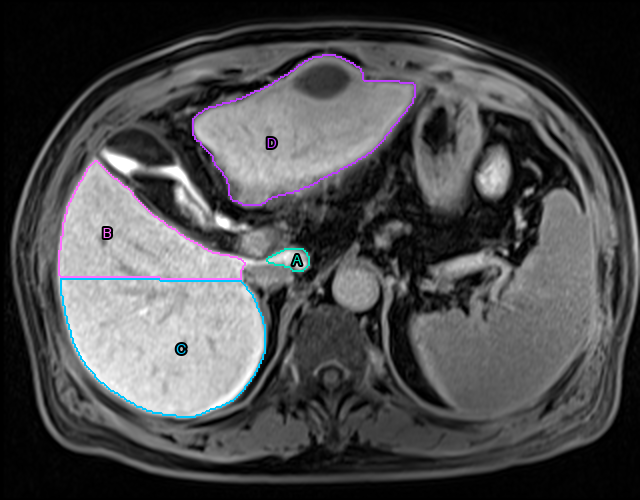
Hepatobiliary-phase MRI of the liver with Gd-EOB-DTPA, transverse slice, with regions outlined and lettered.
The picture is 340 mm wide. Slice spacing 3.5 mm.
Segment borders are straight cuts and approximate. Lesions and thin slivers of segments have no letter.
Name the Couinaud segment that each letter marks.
A: segment I
B: segment V
C: segment VI
D: segment III